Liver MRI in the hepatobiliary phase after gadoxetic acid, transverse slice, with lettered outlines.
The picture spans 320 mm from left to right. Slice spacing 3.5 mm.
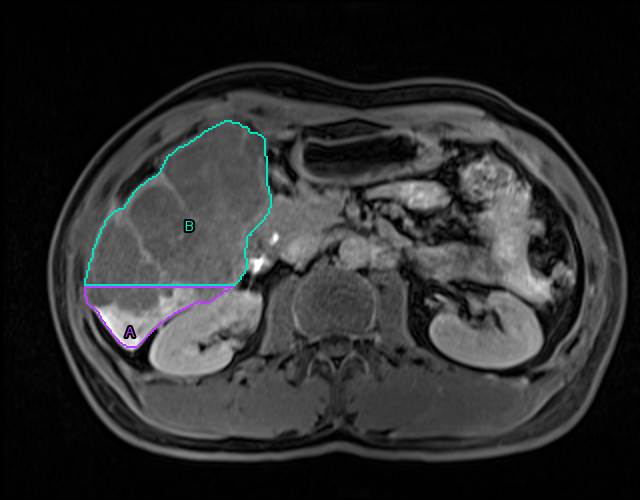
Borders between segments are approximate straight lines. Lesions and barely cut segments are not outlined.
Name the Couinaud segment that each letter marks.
A: segment VI
B: segment V